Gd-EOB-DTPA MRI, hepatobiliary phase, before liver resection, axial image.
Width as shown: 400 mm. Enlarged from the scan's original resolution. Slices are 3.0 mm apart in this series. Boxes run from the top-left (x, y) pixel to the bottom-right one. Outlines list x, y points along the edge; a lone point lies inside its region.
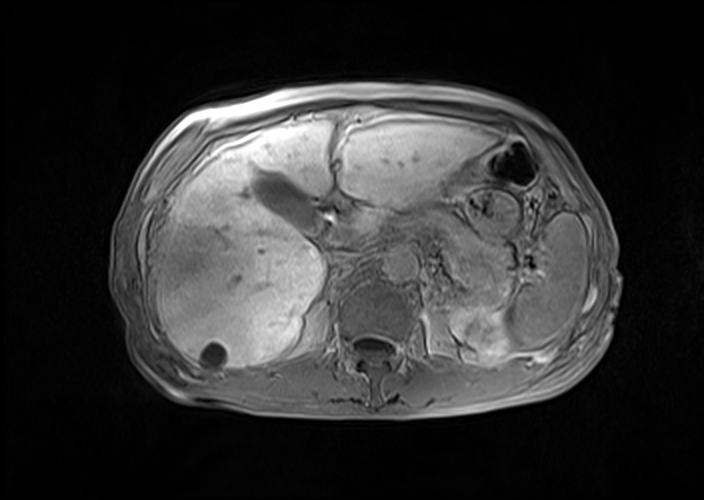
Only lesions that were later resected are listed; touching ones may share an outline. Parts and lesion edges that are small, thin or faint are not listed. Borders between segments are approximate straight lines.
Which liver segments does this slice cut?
Segments I, III, IV, V and VI.
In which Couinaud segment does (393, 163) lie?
Segment III (left lateral section, inferior).
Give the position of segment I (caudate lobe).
Outline 358,206 377,206 378,208 383,208 385,210 385,217 375,229 372,229 367,233 358,233 350,223 350,214 352,213 352,210.
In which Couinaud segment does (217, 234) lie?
Segment V (right anterior section, inferior).
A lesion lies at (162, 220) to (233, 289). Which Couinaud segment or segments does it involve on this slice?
Segment V.
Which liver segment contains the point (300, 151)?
Segment IV (left medial section).